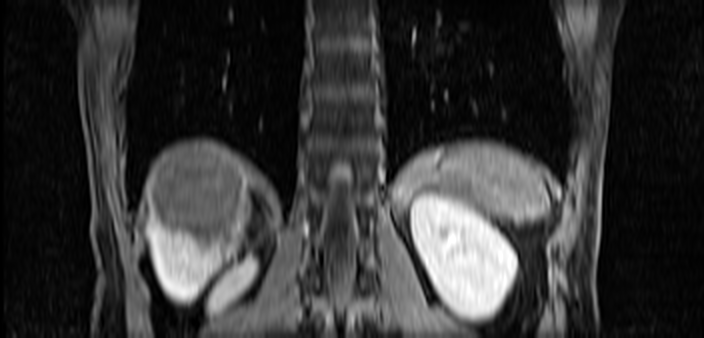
Gd-EOB-DTPA MRI, hepatobiliary phase, before liver resection, coronal reformatted image.
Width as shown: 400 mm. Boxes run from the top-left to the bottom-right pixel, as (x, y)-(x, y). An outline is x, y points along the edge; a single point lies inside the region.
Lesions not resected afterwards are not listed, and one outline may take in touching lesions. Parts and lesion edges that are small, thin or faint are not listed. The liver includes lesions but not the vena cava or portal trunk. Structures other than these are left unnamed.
Liver: outline (178, 143) (217, 143) (219, 148) (226, 148) (238, 158) (247, 170) (243, 194) (249, 215) (243, 230) (231, 233) (238, 242) (219, 244) (221, 248) (234, 248) (233, 257) (221, 258) (213, 273) (188, 300) (177, 300) (164, 289) (154, 262) (150, 233) (146, 230) (150, 225) (148, 180) (152, 178) (154, 159) (161, 158) (167, 148) (176, 148). The spleen is seen at outline (455, 148) (502, 148) (505, 153) (516, 153) (521, 162) (528, 164) (543, 180) (539, 215) (505, 216) (502, 210) (489, 210) (472, 194) (456, 194) (454, 189) (447, 189) (440, 165). The lesion lies at outline (184, 143) (220, 148) (247, 175) (239, 180) (247, 204) (231, 217) (225, 228) (228, 237) (199, 242) (188, 231) (167, 231) (156, 220) (158, 207) (148, 188) (156, 172) (154, 159) (163, 158) (169, 148) (182, 148), 61 mm across on this slice, hypointense to the surrounding liver.